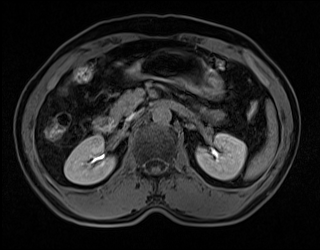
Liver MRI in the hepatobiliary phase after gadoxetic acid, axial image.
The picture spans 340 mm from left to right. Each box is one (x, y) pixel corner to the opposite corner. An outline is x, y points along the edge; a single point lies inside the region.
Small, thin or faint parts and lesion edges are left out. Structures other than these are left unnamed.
On this slice:
- Spleen: outline 269,102 272,104 274,118 277,124 277,136 273,156 269,164 262,171 259,171 253,177 249,176 246,178 245,175 248,167 250,166 250,162 267,144 269,132 267,107
- Right paraspinal muscle group (erector spinae): outline 132,177 139,181 146,179 152,190 152,192 147,191 149,195 139,209 95,218 74,208 68,199 70,194 98,194
- Left paraspinal muscle group (erector spinae): outline 176,177 210,190 238,196 240,204 230,212 211,217 173,208 167,204 166,195 161,196 158,186